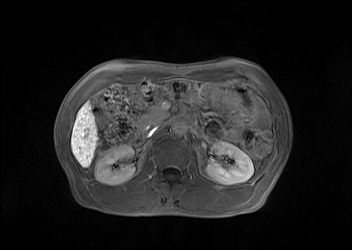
Liver MRI in the hepatobiliary phase after gadoxetic acid, axial slice.
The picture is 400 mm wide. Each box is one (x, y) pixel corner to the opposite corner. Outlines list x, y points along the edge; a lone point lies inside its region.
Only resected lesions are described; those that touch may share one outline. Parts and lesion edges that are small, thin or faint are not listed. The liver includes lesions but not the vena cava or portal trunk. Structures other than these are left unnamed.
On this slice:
- Liver: outline 86,101 89,102 91,112 94,117 96,140 93,157 88,166 84,167 79,163 72,151 71,137 76,115
- Right back muscle group (paraspinal): (143, 195)
- Left back muscle group (paraspinal): (200, 199)